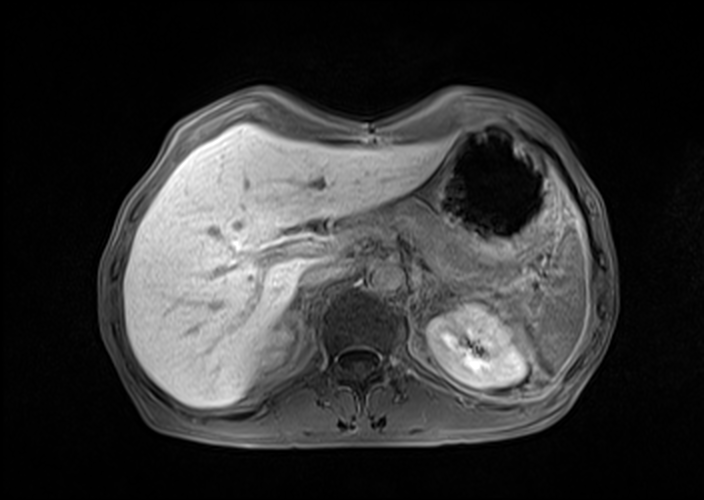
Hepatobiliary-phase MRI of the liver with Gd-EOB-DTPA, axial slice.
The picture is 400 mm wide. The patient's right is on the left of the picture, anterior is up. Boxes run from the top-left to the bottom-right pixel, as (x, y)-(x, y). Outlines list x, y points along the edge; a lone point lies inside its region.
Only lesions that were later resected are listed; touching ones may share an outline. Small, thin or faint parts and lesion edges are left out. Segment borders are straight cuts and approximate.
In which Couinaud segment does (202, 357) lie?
Couinaud segment VI.
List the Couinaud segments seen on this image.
Couinaud segments III, IV, V and VI.
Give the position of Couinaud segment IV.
Outline (242, 124) (267, 126) (296, 142) (311, 142) (311, 221) (278, 229) (277, 239) (256, 213) (256, 208) (242, 195) (236, 182) (222, 169) (216, 156) (208, 151) (212, 138).